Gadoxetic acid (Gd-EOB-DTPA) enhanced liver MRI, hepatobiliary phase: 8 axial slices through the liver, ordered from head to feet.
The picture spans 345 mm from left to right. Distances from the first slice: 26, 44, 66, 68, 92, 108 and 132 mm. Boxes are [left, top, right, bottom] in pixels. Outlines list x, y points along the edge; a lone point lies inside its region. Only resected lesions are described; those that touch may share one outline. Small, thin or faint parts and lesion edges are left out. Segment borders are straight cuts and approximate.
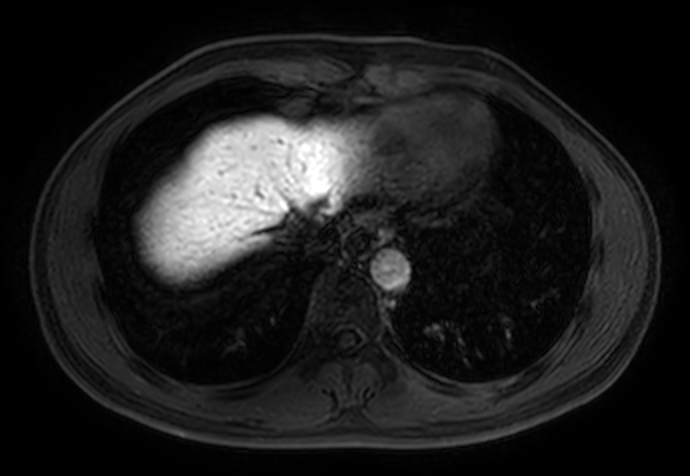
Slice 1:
Seen here: S2, S4, S7 and S8.
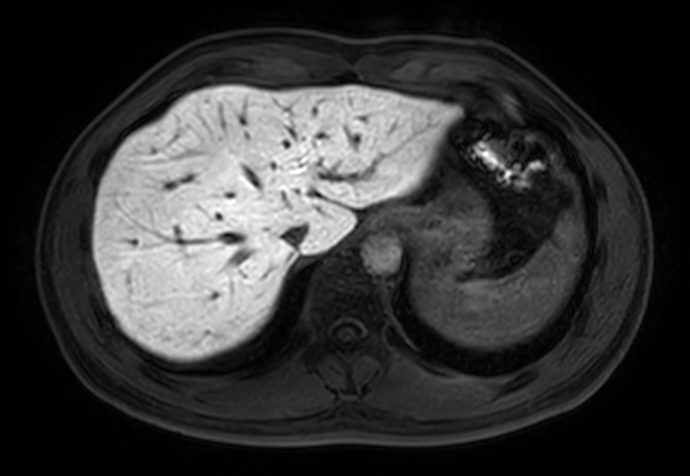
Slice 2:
Seen here: S1, S2, S4, S7 and S8.
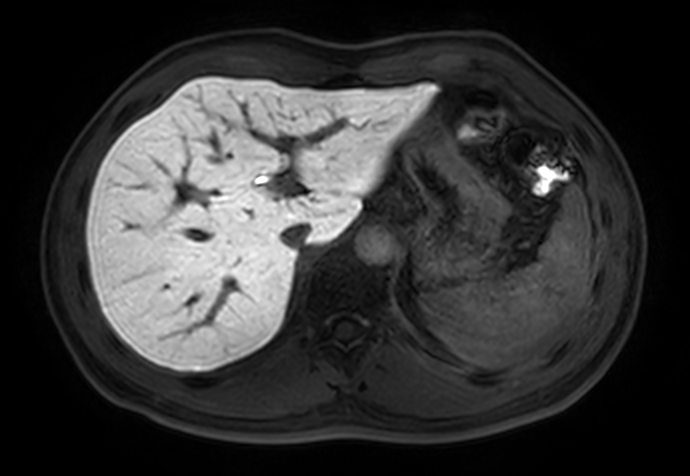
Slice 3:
Seen here: S1, S3, S4, S7 and S8.
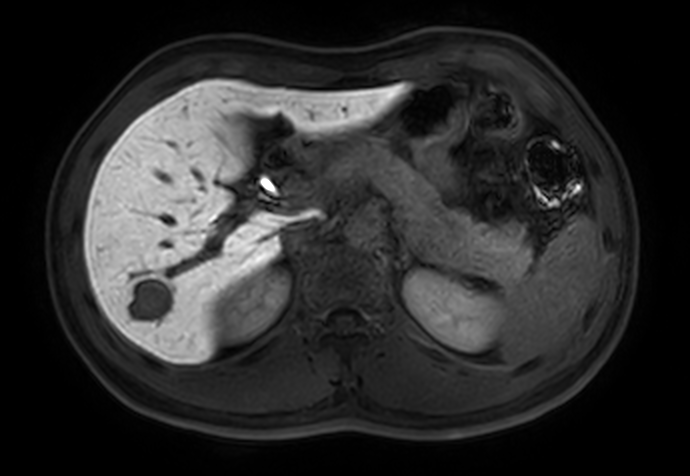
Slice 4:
Seen here: S3, S4, S5 and S6. Liver lesion at [128, 278, 173, 321], in S6, measuring 25 mm on this slice, hypointense to the surrounding liver.
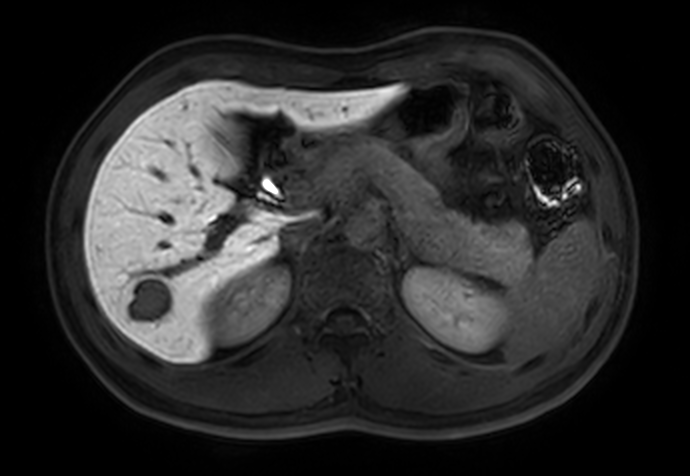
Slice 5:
Seen here: S3, S4, S5 and S6. Liver lesion at [128, 278, 171, 321], located in S6, longest diameter 25 mm here, hypointense to the surrounding liver.
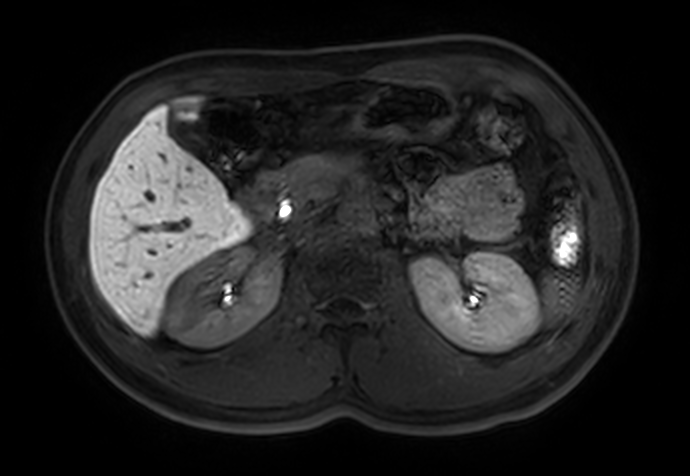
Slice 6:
Seen here: S5 and S6.
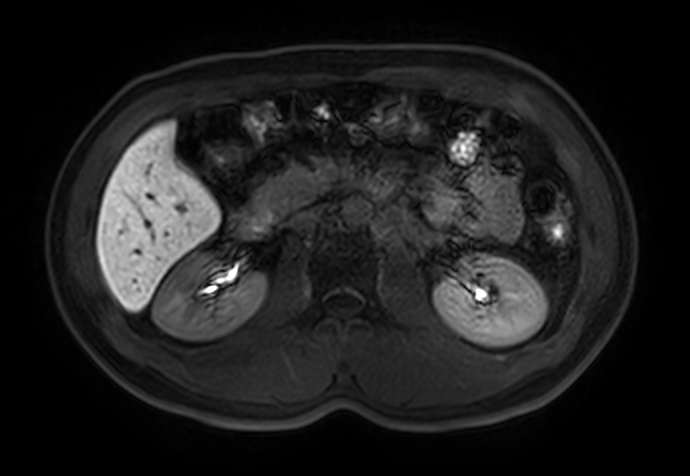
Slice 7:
Seen here: S5 and S6.
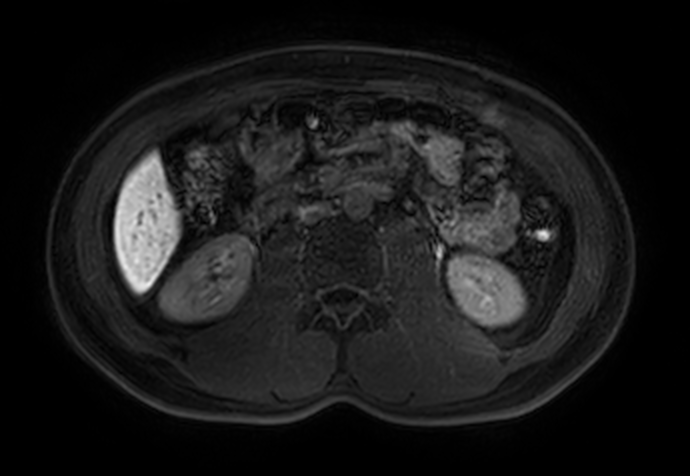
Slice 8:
Seen here: the liver.
Overall: liver lesion in S6, up to 25 mm across; later resected. Histology of the resected specimen: hepatocellular carcinoma.